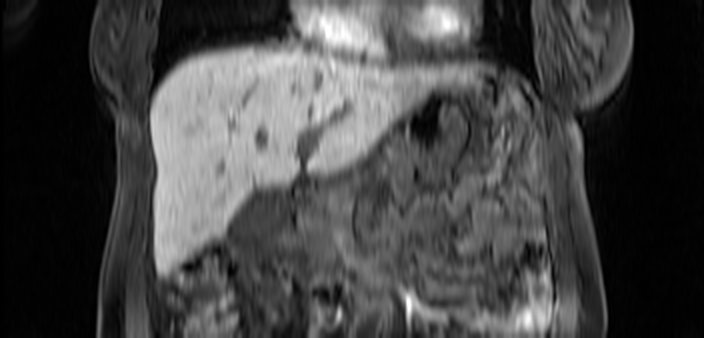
Liver MRI in the hepatobiliary phase after gadoxetic acid, coronal reconstruction from the axial series.
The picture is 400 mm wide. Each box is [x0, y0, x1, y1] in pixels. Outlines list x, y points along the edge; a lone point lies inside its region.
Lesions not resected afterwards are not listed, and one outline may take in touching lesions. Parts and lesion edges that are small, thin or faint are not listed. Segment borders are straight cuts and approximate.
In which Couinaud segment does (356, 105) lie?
Segment II (left lateral section, superior).
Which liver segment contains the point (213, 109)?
Segment VIII (right anterior section, superior).
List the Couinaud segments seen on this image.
Segments II, III, IV, V and VIII.